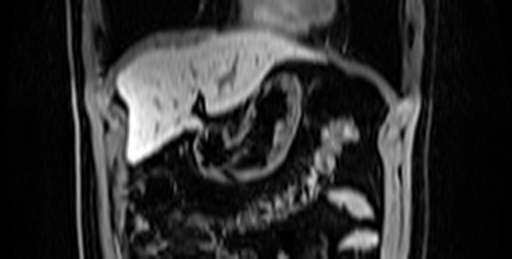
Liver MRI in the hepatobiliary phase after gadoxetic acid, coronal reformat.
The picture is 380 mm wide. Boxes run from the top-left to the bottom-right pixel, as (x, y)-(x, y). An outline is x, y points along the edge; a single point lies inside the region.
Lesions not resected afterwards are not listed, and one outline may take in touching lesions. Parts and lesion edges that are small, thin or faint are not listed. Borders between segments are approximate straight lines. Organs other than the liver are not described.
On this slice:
- Segment II: outline (247, 28) (264, 28) (266, 32) (278, 32) (280, 36) (288, 36) (305, 49) (323, 53) (323, 59) (315, 60) (313, 56) (282, 56) (276, 64) (267, 69) (260, 80) (218, 80) (218, 74) (228, 63) (232, 33) (245, 32)
- Segment III: (204, 81)-(259, 112)
- Segment IV: (120, 32)-(231, 161)
No lesion that was later resected is cut by this slice.